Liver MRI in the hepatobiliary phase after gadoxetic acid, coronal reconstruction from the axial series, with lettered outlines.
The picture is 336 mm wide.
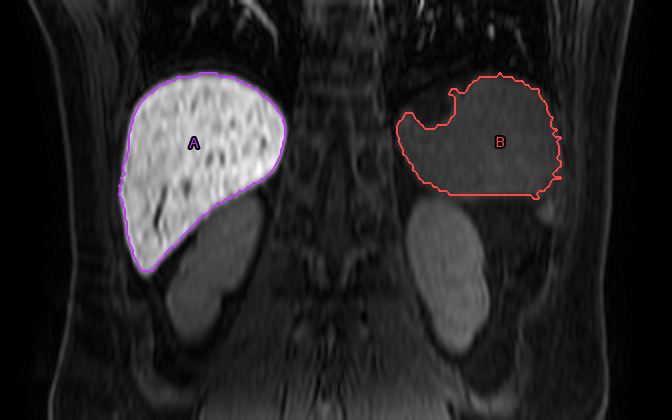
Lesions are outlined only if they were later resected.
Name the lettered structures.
A: liver
B: spleen